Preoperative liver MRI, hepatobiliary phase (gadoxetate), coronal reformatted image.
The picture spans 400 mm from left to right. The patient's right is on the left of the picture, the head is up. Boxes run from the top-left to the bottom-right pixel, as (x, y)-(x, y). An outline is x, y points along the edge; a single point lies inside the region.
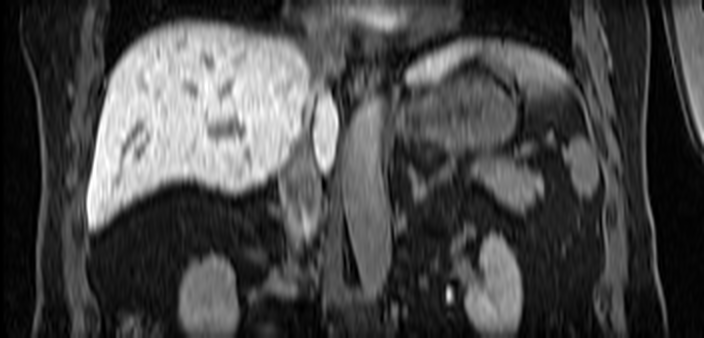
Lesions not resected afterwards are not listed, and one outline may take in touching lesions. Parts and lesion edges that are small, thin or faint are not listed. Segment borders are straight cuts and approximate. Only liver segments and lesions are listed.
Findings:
- S1: outline (311, 79) (321, 80) (321, 93) (331, 96) (339, 117) (335, 157) (327, 172) (318, 167) (310, 135) (316, 122) (311, 120) (299, 128) (293, 157) (278, 168) (274, 143) (282, 122) (310, 88)
- S2: outline (463, 37) (480, 37) (481, 46) (476, 52) (469, 52) (462, 62) (453, 62) (442, 78) (425, 78) (423, 83) (406, 83) (406, 75) (421, 58) (426, 58) (429, 53) (436, 53) (438, 48) (446, 48) (449, 42) (460, 42)
- S5: (86, 116)-(285, 231)
- S8: (100, 16)-(311, 116)
No resected lesion lies on this slice.